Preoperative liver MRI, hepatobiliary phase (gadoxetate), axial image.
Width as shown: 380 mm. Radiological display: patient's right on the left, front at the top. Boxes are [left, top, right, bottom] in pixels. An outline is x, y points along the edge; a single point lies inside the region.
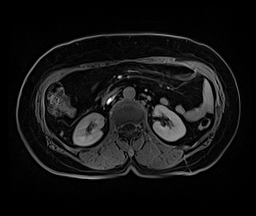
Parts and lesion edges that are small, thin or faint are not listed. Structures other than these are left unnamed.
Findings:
- Right paraspinal muscle group (erector spinae): outline 115,137 117,137 117,141 119,143 123,142 127,146 126,150 123,152 124,161 121,164 118,164 112,167 95,168 86,164 79,157 80,153 93,152 96,151 99,147 108,145
- Left paraspinal muscle group (erector spinae): outline 143,133 147,136 147,139 155,145 159,145 165,148 181,150 180,157 174,163 164,167 154,167 148,164 139,162 136,158 136,152 133,149 133,143 137,140 139,140